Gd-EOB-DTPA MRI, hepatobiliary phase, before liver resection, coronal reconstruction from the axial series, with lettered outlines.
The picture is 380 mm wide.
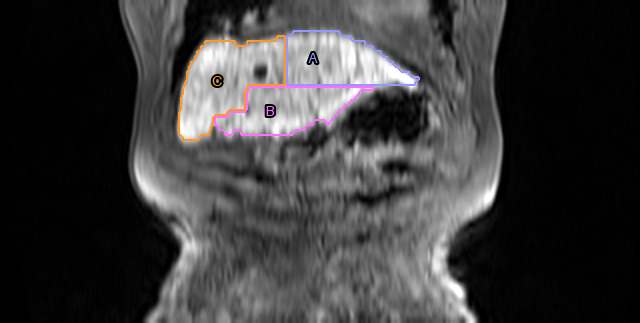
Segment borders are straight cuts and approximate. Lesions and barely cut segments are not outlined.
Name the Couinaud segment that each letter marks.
A: segment II (left lateral section, superior)
B: segment III (left lateral section, inferior)
C: segment IV (left medial section)